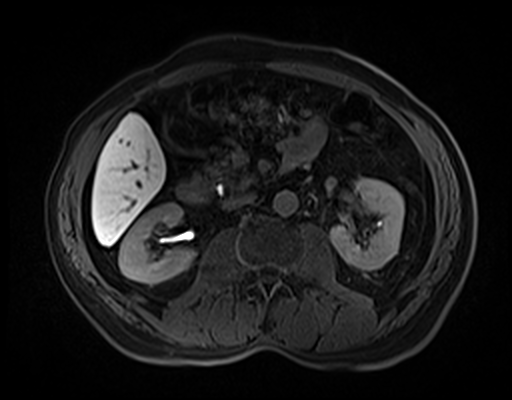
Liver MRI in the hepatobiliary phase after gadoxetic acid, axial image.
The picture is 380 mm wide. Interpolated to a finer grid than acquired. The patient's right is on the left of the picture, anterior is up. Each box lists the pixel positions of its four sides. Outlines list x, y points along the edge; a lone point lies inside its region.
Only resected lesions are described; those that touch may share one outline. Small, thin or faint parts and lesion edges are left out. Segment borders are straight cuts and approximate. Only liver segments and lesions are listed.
Segment V: (131, 159). Segment VI is seen at (112, 212).